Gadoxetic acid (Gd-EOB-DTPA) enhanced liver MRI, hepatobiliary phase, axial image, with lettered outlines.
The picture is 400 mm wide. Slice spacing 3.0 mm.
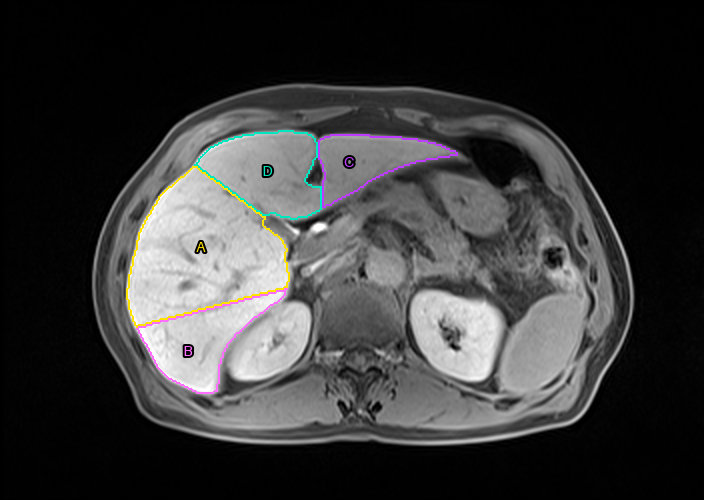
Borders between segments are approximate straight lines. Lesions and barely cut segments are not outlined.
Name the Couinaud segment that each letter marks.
A: segment V (right anterior section, inferior)
B: segment VI (right posterior section, inferior)
C: segment III (left lateral section, inferior)
D: segment IV (left medial section)